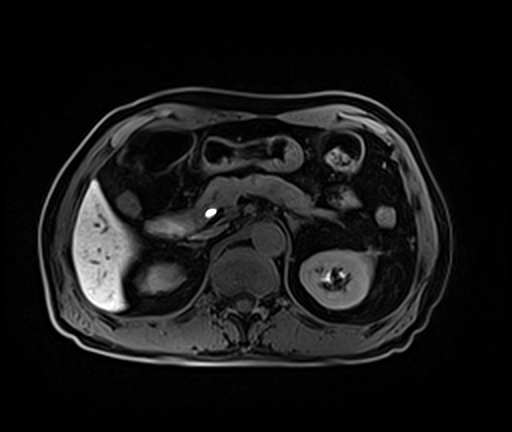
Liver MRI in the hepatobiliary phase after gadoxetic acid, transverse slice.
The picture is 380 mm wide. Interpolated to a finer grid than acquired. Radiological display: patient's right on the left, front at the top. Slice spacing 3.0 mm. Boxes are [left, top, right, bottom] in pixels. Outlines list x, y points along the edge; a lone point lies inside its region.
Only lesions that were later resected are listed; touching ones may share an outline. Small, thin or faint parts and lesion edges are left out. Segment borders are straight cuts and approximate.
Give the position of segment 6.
Outline 74,240 129,242 131,257 119,276 123,298 121,309 98,307 86,297 74,265.
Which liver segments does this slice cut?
Segments 5 and 6.
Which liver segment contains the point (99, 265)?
Segment 6.
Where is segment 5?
Outline 92,182 97,182 97,187 107,207 127,232 129,241 80,241 74,239 78,212.